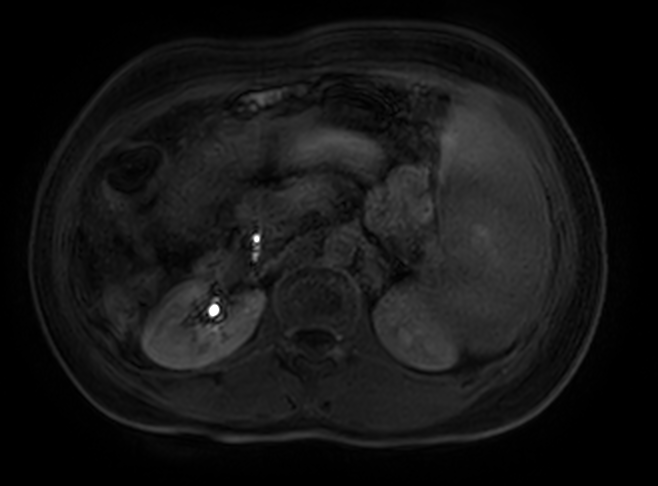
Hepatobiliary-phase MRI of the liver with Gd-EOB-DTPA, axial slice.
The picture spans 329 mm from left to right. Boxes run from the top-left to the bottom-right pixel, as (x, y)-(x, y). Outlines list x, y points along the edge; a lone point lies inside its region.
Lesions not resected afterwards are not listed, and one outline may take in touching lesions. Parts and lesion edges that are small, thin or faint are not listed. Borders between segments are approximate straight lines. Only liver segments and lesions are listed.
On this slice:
- S3: outline (270, 90) (277, 90) (279, 92) (279, 99) (277, 101) (257, 111) (246, 111) (240, 105) (240, 98) (242, 96) (247, 96) (248, 94) (261, 94) (262, 92) (269, 92)
No resected lesion lies on this slice.